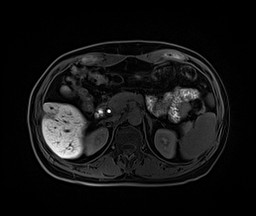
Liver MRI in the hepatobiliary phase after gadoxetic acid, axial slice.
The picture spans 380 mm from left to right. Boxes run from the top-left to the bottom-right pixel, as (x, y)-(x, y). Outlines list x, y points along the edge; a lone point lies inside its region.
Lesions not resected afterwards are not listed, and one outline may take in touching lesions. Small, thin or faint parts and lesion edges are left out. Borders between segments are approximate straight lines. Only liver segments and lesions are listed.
{"segment V": "outline (45, 103) (69, 105) (75, 108) (84, 121) (82, 129) (43, 132) (42, 111)", "segment VI": "outline (78, 130) (81, 130) (81, 151) (78, 155) (74, 157) (62, 157) (58, 155) (48, 145) (43, 135) (43, 133) (45, 132)", "lesion": "outline (46, 114) (53, 114) (55, 116) (55, 118) (54, 119) (52, 119) (51, 118) (46, 118) (45, 117) (45, 115); lying in segment V; 17 mm across on this slice; hypointense to the surrounding liver"}